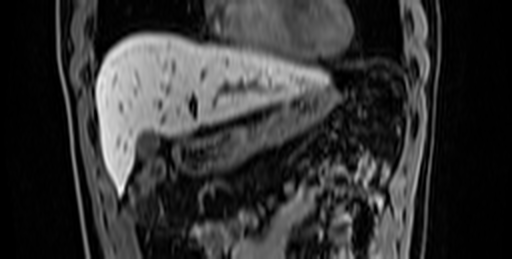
Hepatobiliary-phase MRI of the liver with Gd-EOB-DTPA, coronal reconstruction from the axial series.
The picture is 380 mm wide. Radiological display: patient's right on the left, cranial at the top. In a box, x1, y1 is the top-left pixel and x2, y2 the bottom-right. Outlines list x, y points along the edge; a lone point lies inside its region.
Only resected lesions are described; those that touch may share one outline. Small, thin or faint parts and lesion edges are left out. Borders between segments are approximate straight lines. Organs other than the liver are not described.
Segment II is seen at outline 228,49 253,49 255,53 269,53 271,57 279,57 281,61 293,61 295,65 309,65 311,69 321,69 323,73 326,73 327,79 331,83 214,84 226,63. Segment III: outline 213,85 325,87 309,88 286,100 277,100 275,104 263,104 251,112 241,112 229,120 199,125 196,120 198,101. Segment IV lies at outline 139,32 168,32 195,45 227,49 225,63 211,87 198,100 189,98 189,112 199,128 176,137 157,133 154,128 140,132 128,51 128,37. Segment V: outline 99,105 135,105 137,110 139,132 135,138 133,164 125,179 121,197 118,197 120,191 116,189 116,183 108,172 102,152. Segment VIII is seen at outline 121,40 127,40 135,104 97,105 98,74 108,53.
No resected lesion lies on this slice.